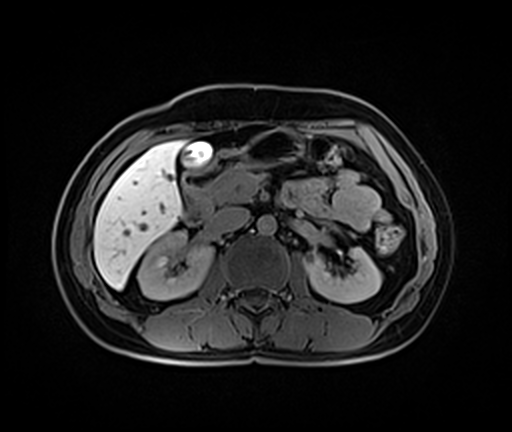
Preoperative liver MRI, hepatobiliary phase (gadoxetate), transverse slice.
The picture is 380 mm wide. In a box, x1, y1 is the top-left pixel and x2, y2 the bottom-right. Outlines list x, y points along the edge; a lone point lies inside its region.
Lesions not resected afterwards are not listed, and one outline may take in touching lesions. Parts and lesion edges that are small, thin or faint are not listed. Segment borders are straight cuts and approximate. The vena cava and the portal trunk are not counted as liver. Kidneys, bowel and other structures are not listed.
Liver: x1=94 y1=142 x2=181 y2=289. The right paraspinal musculature lies at x1=144 y1=306 x2=251 y2=349. The left paraspinal musculature lies at x1=260 y1=308 x2=371 y2=349.
This slice passes through no resected lesion.